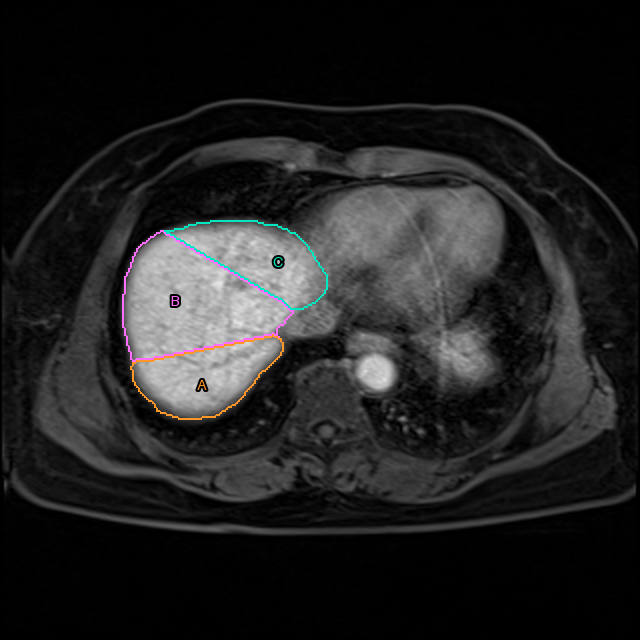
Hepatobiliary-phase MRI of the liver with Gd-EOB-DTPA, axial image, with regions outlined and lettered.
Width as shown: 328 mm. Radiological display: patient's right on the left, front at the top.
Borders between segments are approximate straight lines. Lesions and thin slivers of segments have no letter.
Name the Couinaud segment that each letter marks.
A: segment VII (right posterior section, superior)
B: segment VIII (right anterior section, superior)
C: segment IV (left medial section)